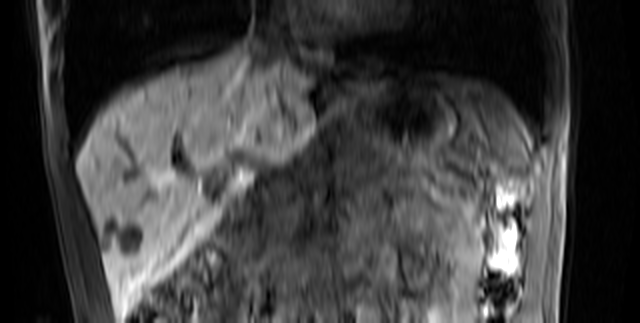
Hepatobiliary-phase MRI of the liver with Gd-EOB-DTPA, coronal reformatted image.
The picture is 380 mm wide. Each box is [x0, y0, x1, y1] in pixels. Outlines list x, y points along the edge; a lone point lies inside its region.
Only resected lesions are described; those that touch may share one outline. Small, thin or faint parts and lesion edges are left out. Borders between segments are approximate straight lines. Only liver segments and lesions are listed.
{"S1": "outline 283,86 296,86 309,97 313,134 297,155 289,155 287,160 268,160 254,145 248,145 246,132 260,97 267,91 280,91", "S2": "outline 274,66 293,66 295,71 303,71 309,82 307,95 296,85 283,85 280,90 267,90 264,95 264,71 272,71", "S4": "outline 252,71 263,71 263,95 259,97 245,135 242,135 242,107", "S5": "outline 173,166 240,166 251,172 251,180 244,196 225,203 225,215 195,251 143,287 118,322 106,263 98,256 98,218 84,195 78,167", "S8": "outline 229,50 247,56 251,71 241,107 241,139 235,142 238,166 197,166 178,150 172,166 78,166 96,117 119,91 154,81 176,66 214,61", "hepatic lesion": "outline 107,217 143,218 141,223 143,240 139,248 139,256 122,256 118,246 111,246 109,251 100,251 98,238 102,235; lying in S5; measuring 32 mm on this slice; hypointense to the surrounding liver"}